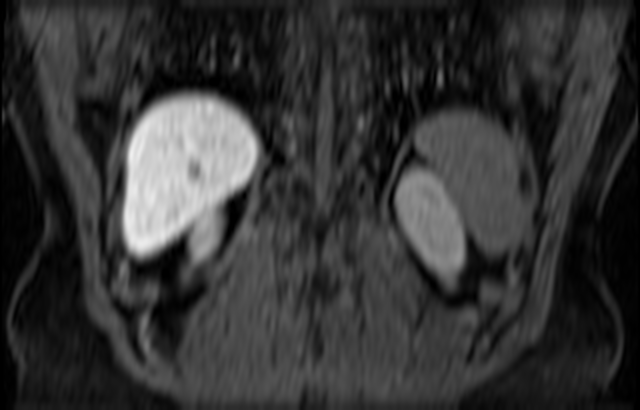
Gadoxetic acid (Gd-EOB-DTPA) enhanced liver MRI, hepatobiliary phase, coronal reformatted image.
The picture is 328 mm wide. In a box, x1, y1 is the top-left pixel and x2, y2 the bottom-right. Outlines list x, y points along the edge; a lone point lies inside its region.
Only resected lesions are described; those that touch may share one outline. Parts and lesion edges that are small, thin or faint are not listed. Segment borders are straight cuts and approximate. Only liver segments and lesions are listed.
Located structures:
- Couinaud segment VI: (164, 195)
- Couinaud segment VII: (189, 123)
- Liver lesion: x1=188 y1=150 x2=203 y2=183; in Couinaud segment VI; measuring 17 mm on this slice; hypointense relative to the liver